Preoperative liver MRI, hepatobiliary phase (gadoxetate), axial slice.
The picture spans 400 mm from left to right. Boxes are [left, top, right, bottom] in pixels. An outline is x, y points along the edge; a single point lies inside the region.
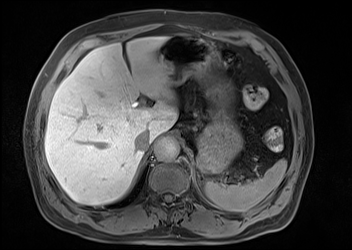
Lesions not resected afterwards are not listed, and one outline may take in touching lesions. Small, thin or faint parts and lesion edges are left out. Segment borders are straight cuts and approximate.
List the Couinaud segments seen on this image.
Segments I, III, IV, VII and VIII.
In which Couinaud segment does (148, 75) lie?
Segment III.
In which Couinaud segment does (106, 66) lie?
Segment IV.
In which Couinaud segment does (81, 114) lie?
Segment VIII.